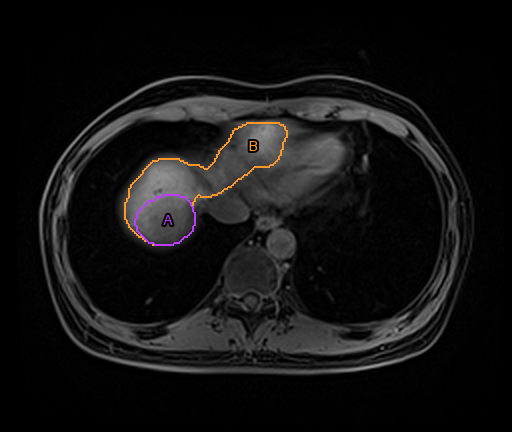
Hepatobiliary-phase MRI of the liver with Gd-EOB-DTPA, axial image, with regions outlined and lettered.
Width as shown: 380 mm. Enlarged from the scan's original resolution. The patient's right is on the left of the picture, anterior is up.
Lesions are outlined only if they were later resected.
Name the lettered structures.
A: hepatic lesion (later resected)
B: liver